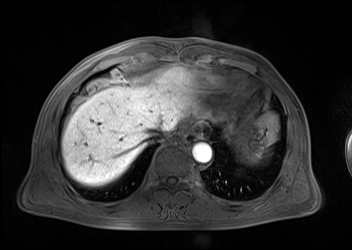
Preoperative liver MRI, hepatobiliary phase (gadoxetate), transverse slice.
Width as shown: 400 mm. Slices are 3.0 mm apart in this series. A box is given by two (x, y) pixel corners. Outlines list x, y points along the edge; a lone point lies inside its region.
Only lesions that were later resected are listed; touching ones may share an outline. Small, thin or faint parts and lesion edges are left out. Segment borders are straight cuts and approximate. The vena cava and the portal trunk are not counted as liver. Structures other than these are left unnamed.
{"liver": "outline (175, 67) (185, 69) (195, 78) (196, 100) (194, 109) (180, 118) (172, 128) (163, 129) (161, 127) (160, 131) (156, 135) (148, 135) (147, 143) (125, 169) (109, 181) (101, 184) (88, 184) (74, 178) (65, 165) (62, 139) (67, 125) (77, 109) (88, 99) (106, 89) (114, 86) (146, 86) (163, 73)"}